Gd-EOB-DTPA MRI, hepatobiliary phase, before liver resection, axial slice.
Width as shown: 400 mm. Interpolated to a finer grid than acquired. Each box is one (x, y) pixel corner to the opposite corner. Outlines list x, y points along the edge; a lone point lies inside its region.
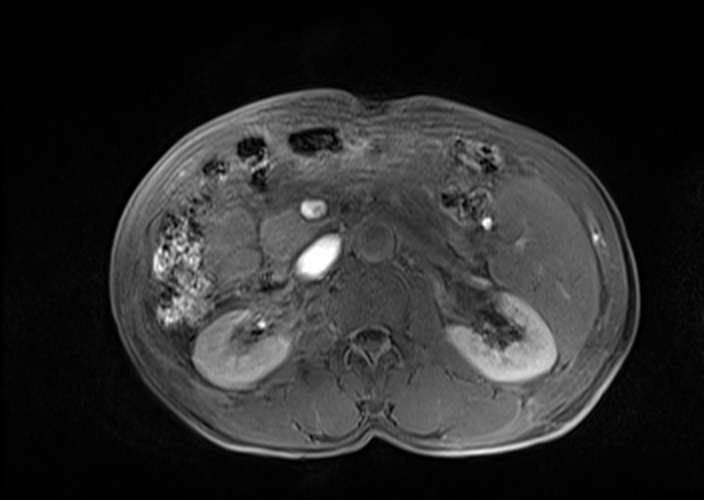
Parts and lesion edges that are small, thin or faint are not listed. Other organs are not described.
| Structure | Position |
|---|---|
| spleen | (488, 176) to (599, 369) |
| right back muscle group (paraspinal) | (220, 368) to (359, 443) |
| left back muscle group (paraspinal) | (378, 366) to (515, 439) |